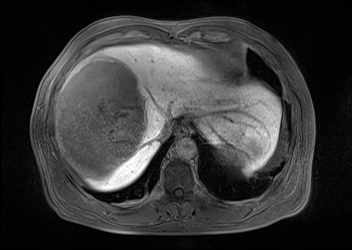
Hepatobiliary-phase MRI of the liver with Gd-EOB-DTPA, axial image.
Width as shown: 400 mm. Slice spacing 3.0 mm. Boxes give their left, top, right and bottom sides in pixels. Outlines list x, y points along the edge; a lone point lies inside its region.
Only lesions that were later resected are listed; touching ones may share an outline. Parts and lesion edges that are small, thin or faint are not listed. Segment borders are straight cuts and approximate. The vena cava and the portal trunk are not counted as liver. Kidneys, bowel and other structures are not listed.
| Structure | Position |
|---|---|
| liver | left=55, top=45, right=281, bottom=190 |
| hepatic lesion | left=58, top=56, right=148, bottom=178; located in segment VIII; longest diameter 140 mm here; darker than the surrounding parenchyma |